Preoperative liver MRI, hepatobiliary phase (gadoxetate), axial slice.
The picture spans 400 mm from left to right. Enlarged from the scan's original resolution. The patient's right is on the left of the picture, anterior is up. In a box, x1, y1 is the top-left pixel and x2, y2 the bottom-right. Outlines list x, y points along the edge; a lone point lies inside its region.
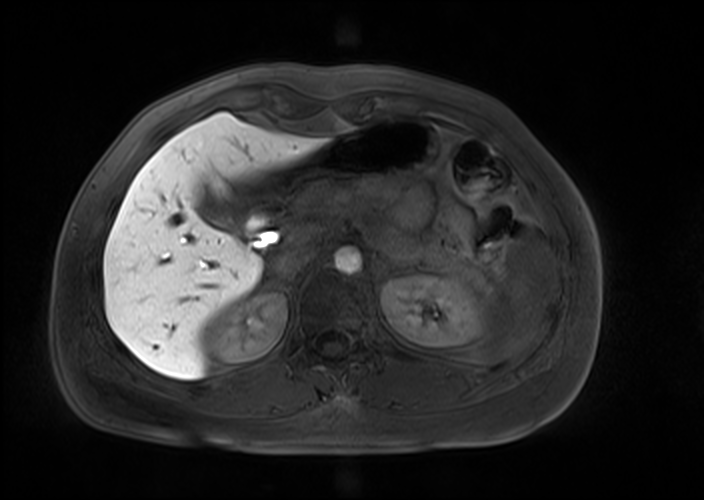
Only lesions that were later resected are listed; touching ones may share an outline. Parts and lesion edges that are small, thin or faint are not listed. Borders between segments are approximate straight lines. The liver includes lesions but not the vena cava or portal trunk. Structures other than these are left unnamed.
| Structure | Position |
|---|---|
| liver | outline 216,112 233,114 264,132 331,138 331,143 283,165 266,165 253,179 235,187 208,185 199,192 197,217 214,230 239,236 248,248 261,254 263,269 251,291 232,297 203,322 197,336 203,360 201,375 182,379 144,363 112,329 104,311 104,248 138,170 174,134 |
| spleen | outline 530,242 541,242 545,257 549,258 549,287 545,288 541,311 537,312 533,323 519,335 510,337 498,323 498,308 504,303 506,282 512,279 512,258 517,258 |
| right paraspinal muscle group | (271, 390) |
| left paraspinal muscle group | (409, 384) |
This slice passes through no resected lesion.